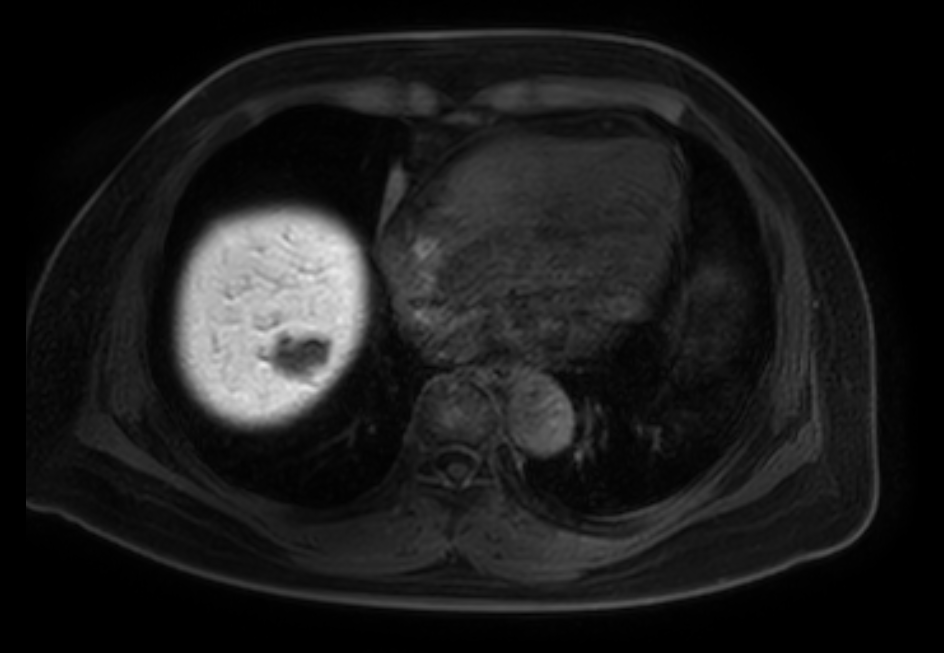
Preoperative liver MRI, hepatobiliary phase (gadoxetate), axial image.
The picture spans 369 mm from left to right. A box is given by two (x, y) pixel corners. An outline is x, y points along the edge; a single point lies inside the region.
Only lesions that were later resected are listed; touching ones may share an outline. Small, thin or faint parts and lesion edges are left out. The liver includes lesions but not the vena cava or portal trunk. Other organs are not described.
{"liver": "outline (278, 211) (321, 217) (351, 241) (361, 276) (360, 326) (343, 361) (304, 398) (283, 411) (241, 417) (206, 400) (186, 372) (179, 340) (181, 296) (193, 257) (216, 228)", "liver lesion": "outline (284, 331) (298, 339) (308, 335) (323, 335) (332, 343) (328, 353) (329, 366) (315, 376) (313, 383) (300, 384) (296, 378) (288, 380) (281, 373) (274, 374) (270, 362) (259, 357) (260, 350) (265, 346) (270, 348) (274, 339); 29 mm across on this slice; hypointense to the surrounding liver"}